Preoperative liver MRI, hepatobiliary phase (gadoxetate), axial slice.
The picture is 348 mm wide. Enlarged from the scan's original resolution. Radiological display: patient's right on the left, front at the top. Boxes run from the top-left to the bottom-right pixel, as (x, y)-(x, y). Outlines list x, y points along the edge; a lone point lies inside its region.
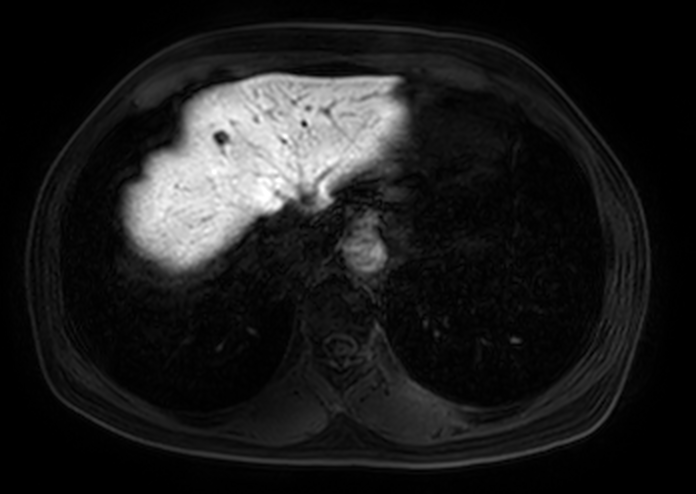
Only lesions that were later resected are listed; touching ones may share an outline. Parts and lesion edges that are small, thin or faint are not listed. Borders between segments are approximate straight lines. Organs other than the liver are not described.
Segment 2 is seen at outline (268, 76) (311, 76) (320, 80) (336, 76) (393, 76) (403, 82) (391, 95) (405, 112) (407, 129) (375, 163) (322, 181) (278, 205) (234, 89) (234, 82). Segment 4 lies at outline (226, 84) (233, 84) (233, 89) (237, 94) (267, 179) (275, 194) (277, 200) (275, 207) (184, 109) (186, 102) (194, 94) (210, 88) (221, 88). Segment 7 lies at (201, 255). Segment 8 lies at outline (182, 110) (273, 207) (223, 245) (156, 259) (132, 237) (124, 202) (130, 186) (148, 173) (152, 160) (160, 152) (182, 143).
This slice passes through no resected lesion.